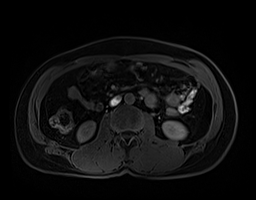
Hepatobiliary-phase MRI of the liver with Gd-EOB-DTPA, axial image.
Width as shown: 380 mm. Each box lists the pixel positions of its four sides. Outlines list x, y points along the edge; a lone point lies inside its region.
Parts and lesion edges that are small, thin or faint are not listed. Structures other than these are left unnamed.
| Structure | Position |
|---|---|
| right paraspinal muscle group (erector spinae) | left=72, top=147, right=125, bottom=172 |
| left paraspinal muscle group (erector spinae) | left=130, top=145, right=183, bottom=172 |